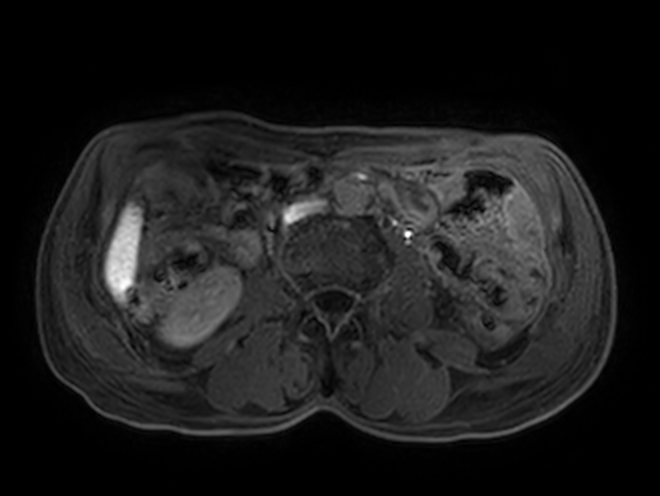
Gadoxetic acid (Gd-EOB-DTPA) enhanced liver MRI, hepatobiliary phase, transverse slice.
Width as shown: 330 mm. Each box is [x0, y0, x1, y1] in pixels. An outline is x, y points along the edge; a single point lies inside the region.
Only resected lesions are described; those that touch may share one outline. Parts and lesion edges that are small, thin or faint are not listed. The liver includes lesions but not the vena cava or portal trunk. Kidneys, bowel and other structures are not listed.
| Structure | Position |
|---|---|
| liver | [106, 210, 139, 295] |
| right back muscle group (paraspinal) | [210, 320, 307, 409] |
| left back muscle group (paraspinal) | [346, 344, 449, 419] |
This slice passes through no resected lesion.